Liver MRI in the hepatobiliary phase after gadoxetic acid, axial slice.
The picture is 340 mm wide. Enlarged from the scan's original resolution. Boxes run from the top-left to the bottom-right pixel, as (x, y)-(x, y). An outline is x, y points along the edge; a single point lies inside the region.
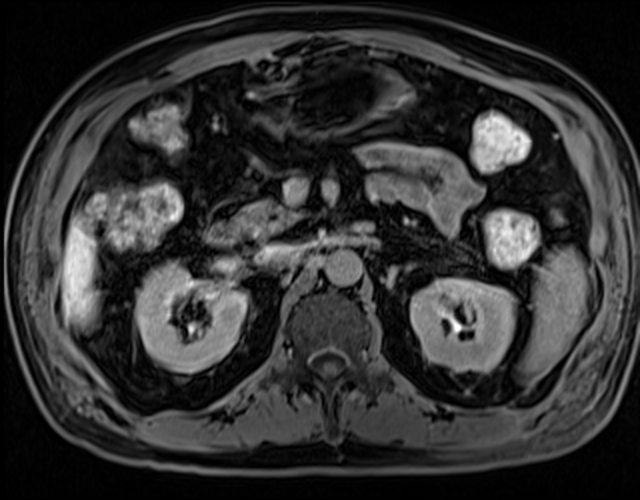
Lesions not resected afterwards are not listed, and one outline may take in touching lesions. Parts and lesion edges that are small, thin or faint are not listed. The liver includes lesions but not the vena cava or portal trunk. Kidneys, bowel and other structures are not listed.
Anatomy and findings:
- Liver: (64, 218)-(99, 325)
- Spleen: (526, 254)-(581, 369)
- Right paraspinal musculature: outline (274, 386) (288, 402) (307, 394) (319, 404) (321, 421) (307, 435) (289, 441) (262, 439) (249, 445) (186, 445) (156, 439) (150, 433) (150, 426) (163, 422) (164, 418) (229, 424) (256, 399) (258, 392)
- Left paraspinal musculature: (340, 390)-(515, 443)
No resected lesion lies on this slice.